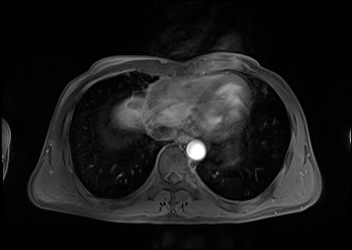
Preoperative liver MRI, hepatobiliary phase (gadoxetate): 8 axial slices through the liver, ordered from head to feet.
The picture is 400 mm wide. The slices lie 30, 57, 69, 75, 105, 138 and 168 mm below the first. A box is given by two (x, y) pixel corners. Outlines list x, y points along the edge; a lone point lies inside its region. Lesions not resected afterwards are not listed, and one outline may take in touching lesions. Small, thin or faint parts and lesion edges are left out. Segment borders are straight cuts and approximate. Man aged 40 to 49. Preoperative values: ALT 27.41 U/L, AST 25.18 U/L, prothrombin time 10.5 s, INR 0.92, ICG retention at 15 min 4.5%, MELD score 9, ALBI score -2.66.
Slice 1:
Shows segment VIII.
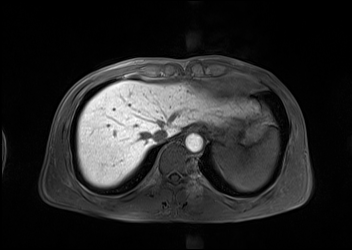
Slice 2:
Shows segments I, II, IV, VII and VIII.
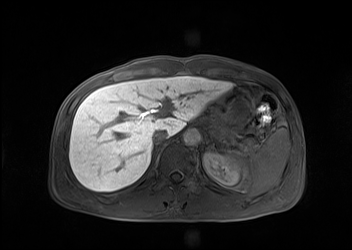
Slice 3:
Shows segments I, II, IV, VII and VIII.
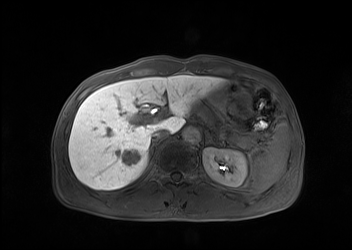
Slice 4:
Shows segments I, III, IV, VII and VIII. Liver lesion at (121, 149)-(141, 166), located in segment VII, 25 mm across on this slice, hypointense relative to the liver.
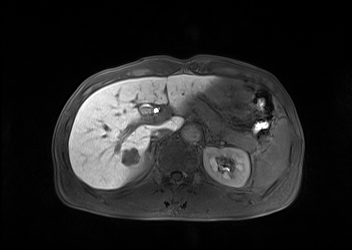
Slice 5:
Shows segments I, III, IV, VII and VIII. Liver lesion at (121, 147)-(140, 166), lying in segment VII, longest diameter 24 mm here, hypointense to the surrounding liver.
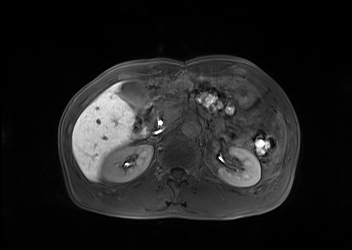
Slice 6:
Shows segments V and VI.
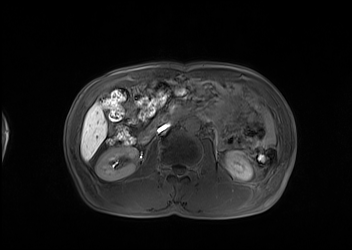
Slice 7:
Shows the liver.
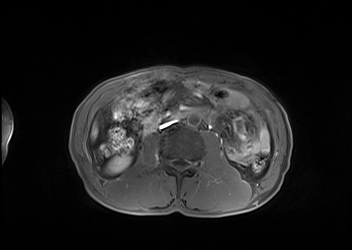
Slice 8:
Shows segment VI.
Overall: liver lesion in segment VII, partly also segment VI, up to 25 mm across; later resected. Pathology result on record: hepatocellular carcinoma. Non-tumoral liver on pathology: fibrosis or cirrhosis.
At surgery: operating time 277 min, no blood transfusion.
No post-hepatectomy liver failure of grade B or C was recorded.